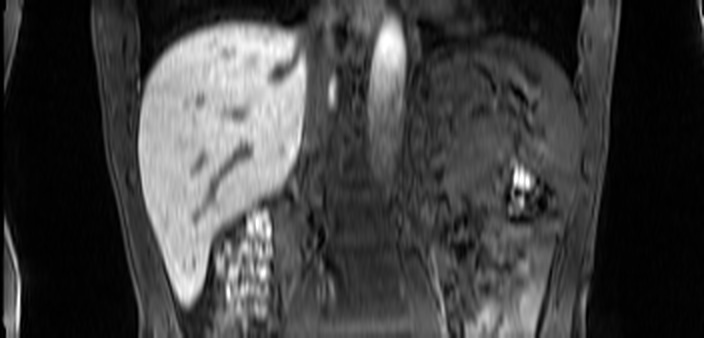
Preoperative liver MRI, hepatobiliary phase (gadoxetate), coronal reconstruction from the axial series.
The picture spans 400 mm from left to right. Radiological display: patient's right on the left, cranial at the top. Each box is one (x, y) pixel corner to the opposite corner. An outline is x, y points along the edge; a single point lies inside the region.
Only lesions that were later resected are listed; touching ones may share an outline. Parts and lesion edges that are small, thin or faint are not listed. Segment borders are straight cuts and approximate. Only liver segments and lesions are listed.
{"segment I": "(328, 74) to (337, 110)", "segment VI": "outline 138,148 281,148 283,153 297,154 285,179 263,184 267,194 259,194 240,216 215,233 201,294 190,311 182,310 162,262 138,178", "segment VII": "(138, 21) to (307, 147)", "segment VIII": "outline 297,95 305,95 305,114 301,117 299,147 293,147 291,142 281,142 266,128 276,125 275,116 296,114 294,110 281,110 280,107 288,106"}
This slice passes through no resected lesion.